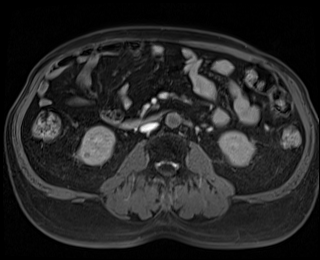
Gadoxetic acid (Gd-EOB-DTPA) enhanced liver MRI, hepatobiliary phase, axial image.
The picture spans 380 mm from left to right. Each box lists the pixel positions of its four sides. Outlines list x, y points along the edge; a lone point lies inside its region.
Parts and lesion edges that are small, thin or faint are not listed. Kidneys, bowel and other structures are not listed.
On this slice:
- Right paraspinal muscle group: left=106, top=185, right=159, bottom=219
- Left paraspinal muscle group: left=174, top=184, right=226, bottom=220